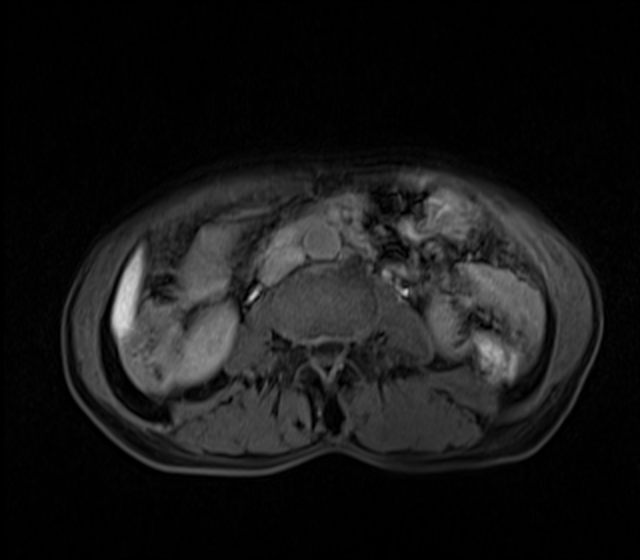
Gadoxetic acid (Gd-EOB-DTPA) enhanced liver MRI, hepatobiliary phase, axial image.
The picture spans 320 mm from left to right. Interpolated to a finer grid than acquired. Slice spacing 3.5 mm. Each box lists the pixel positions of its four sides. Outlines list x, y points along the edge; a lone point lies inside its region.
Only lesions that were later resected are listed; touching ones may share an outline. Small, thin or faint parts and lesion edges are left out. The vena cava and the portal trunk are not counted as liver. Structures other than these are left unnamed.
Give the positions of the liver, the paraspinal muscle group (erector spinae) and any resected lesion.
The liver lies at outline (140, 246) (143, 246) (143, 269) (139, 280) (139, 291) (135, 296) (133, 317) (125, 333) (116, 339) (112, 335) (110, 316) (118, 297) (118, 286) (126, 271) (126, 264). Right paraspinal muscle group (erector spinae): left=180, top=382, right=309, bottom=453. Left paraspinal muscle group (erector spinae): left=346, top=386, right=477, bottom=449.
This slice passes through no resected lesion.